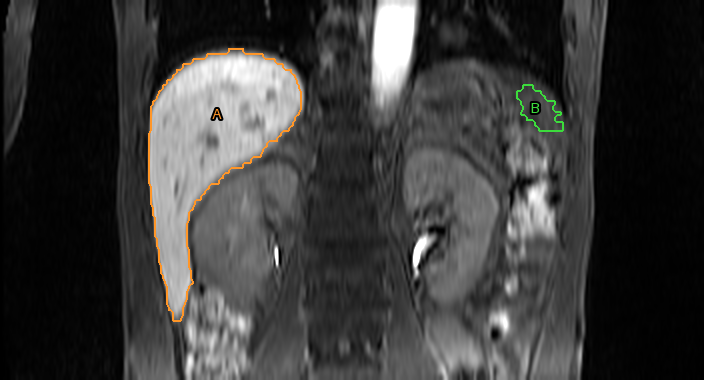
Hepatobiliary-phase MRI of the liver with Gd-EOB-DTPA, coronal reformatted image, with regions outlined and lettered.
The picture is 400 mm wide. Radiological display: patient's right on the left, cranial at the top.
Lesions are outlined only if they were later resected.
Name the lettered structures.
A: liver
B: spleen